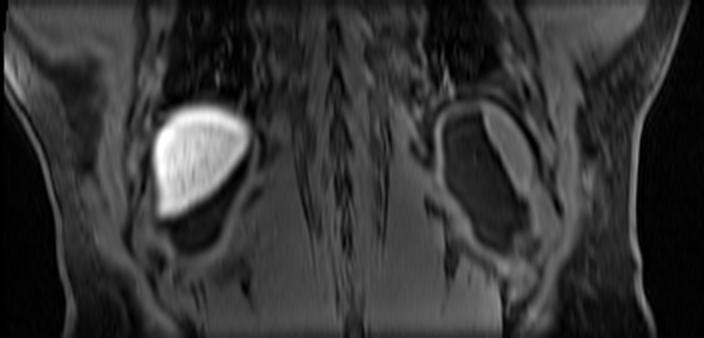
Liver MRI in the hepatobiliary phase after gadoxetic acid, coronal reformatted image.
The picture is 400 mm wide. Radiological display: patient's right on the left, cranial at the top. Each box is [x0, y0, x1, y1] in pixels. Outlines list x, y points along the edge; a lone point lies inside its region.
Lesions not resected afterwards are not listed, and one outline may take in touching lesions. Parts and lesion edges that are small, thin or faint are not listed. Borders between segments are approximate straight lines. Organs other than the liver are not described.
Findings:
- S6: [152, 116, 247, 216]
- S7: [172, 106, 237, 115]
This slice passes through no resected lesion.